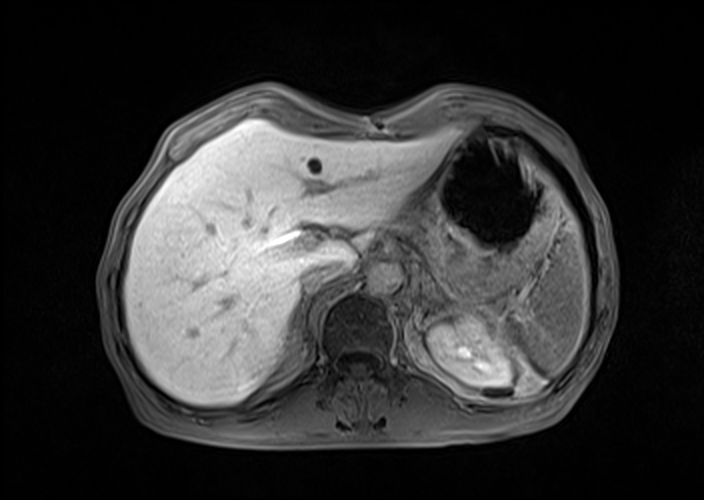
Liver MRI in the hepatobiliary phase after gadoxetic acid, transverse slice.
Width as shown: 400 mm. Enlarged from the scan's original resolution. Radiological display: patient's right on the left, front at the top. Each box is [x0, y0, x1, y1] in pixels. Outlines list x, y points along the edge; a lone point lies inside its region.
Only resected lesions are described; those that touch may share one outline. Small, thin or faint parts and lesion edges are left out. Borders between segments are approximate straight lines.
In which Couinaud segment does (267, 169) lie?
Segment IV.
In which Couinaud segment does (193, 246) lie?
Segment VIII.
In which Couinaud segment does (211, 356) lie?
Segment VII.
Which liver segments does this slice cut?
Segments I, III, IV, VII and VIII.